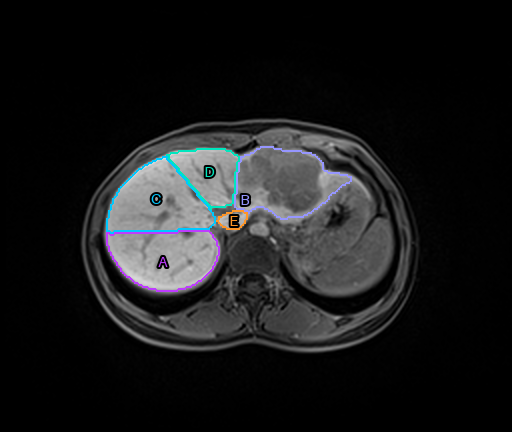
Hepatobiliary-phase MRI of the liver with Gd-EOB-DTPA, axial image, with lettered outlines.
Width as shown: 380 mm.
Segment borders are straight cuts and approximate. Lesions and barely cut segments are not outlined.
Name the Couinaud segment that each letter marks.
A: segment VII (right posterior section, superior)
B: segment II (left lateral section, superior)
C: segment VIII (right anterior section, superior)
D: segment IV (left medial section)
E: segment I (caudate lobe)